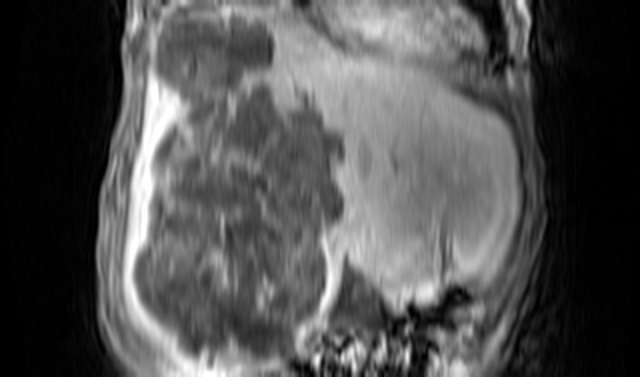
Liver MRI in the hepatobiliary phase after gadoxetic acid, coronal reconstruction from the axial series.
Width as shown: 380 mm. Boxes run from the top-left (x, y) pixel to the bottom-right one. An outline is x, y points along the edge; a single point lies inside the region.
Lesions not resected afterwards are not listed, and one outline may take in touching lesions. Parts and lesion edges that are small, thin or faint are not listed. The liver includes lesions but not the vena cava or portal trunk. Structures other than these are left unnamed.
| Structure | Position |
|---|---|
| liver | (122, 0) to (521, 376) |
| lesion | (132, 0) to (345, 376); 233 mm across on this slice; hypointense relative to the liver |